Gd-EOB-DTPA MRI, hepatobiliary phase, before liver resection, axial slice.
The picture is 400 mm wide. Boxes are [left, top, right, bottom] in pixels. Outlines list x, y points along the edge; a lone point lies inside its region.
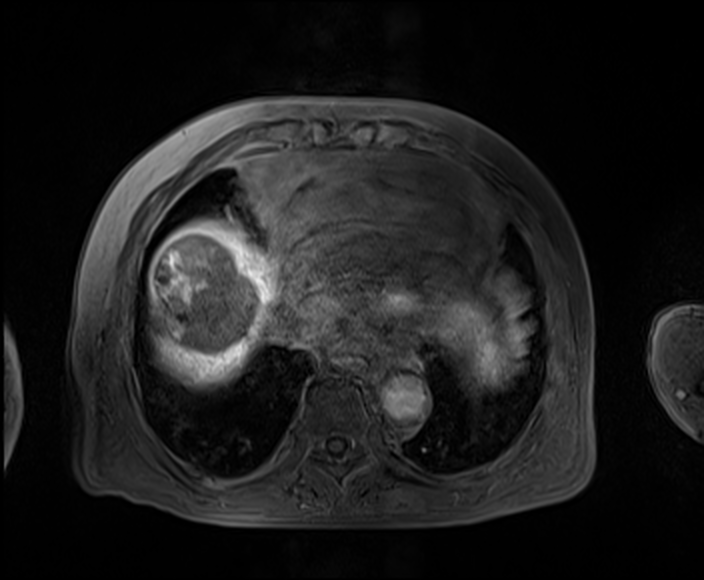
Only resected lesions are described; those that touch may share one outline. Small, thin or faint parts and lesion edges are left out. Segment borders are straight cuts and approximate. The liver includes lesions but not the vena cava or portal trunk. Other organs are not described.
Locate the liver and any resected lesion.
Liver: outline 196,222 215,222 221,226 259,258 269,272 269,291 261,327 251,334 253,345 249,355 233,375 217,381 194,381 176,373 156,341 150,317 150,266 154,254 172,232 and point (463, 320). Lesion: outline 188,232 217,236 259,288 259,307 249,335 223,353 200,353 174,343 166,333 162,302 152,287 152,270 160,250, located in segment VIII, measuring 72 mm on this slice, darker than the surrounding parenchyma.